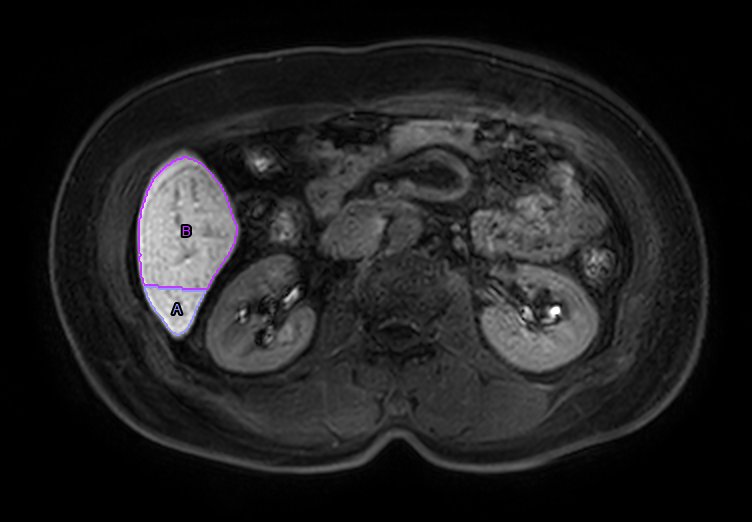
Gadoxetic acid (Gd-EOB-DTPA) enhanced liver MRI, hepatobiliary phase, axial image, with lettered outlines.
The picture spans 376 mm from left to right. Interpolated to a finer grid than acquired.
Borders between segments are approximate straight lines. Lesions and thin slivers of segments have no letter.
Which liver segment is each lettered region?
A: segment 6
B: segment 5